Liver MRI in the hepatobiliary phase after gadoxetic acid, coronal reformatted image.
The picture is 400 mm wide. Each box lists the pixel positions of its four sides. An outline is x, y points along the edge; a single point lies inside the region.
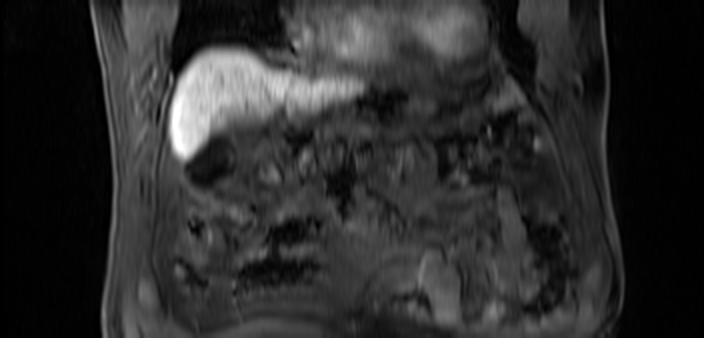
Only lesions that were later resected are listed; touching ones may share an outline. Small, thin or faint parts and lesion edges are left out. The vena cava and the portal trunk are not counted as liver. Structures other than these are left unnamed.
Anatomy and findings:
- Liver: outline (210, 48) (239, 48) (241, 53) (252, 53) (267, 69) (298, 74) (301, 79) (346, 74) (349, 79) (360, 79) (361, 88) (358, 94) (331, 99) (328, 105) (279, 105) (268, 115) (227, 120) (224, 126) (209, 131) (198, 147) (179, 152) (172, 130) (176, 91) (190, 64)
This slice passes through no resected lesion.